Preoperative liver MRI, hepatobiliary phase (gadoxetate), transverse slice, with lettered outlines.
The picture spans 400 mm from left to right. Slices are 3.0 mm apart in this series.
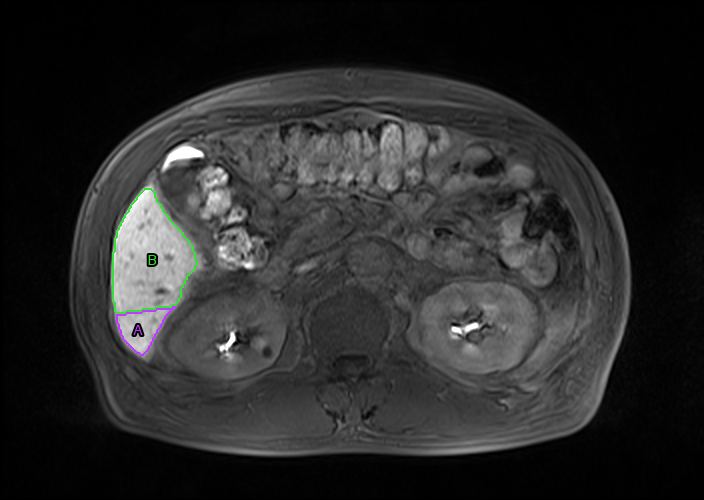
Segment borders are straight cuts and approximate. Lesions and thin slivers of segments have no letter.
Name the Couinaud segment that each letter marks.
A: S6
B: S5